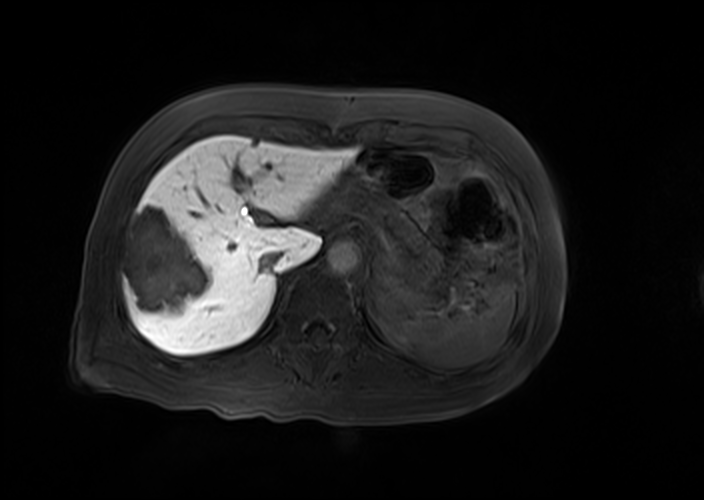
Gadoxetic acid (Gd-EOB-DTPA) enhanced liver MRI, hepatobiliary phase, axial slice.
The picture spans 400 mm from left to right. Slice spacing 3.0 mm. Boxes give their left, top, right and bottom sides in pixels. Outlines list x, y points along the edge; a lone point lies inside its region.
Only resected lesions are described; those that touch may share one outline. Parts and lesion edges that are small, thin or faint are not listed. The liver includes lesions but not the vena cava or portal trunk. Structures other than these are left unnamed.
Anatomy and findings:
- Liver: outline (216, 134) (243, 134) (252, 146) (359, 151) (293, 217) (254, 205) (254, 180) (233, 168) (231, 185) (250, 222) (303, 228) (321, 236) (321, 245) (281, 273) (274, 264) (284, 252) (261, 252) (259, 267) (273, 274) (275, 295) (245, 341) (174, 355) (152, 343) (126, 309) (124, 232) (150, 180) (188, 146)
- Spleen: outline (500, 292) (507, 292) (507, 299) (511, 300) (511, 315) (507, 316) (503, 335) (493, 349) (469, 363) (440, 363) (422, 353) (422, 342) (436, 332) (449, 332) (458, 322) (477, 322) (480, 316) (485, 316)
- Liver lesion: outline (146, 204) (165, 212) (169, 225) (185, 240) (209, 278) (205, 291) (195, 297) (186, 295) (185, 305) (177, 313) (168, 311) (165, 305) (157, 313) (138, 309) (136, 296) (124, 275) (130, 224); longest diameter 65 mm here; hypointense relative to the liver